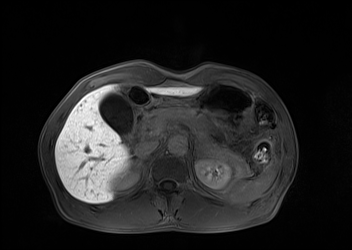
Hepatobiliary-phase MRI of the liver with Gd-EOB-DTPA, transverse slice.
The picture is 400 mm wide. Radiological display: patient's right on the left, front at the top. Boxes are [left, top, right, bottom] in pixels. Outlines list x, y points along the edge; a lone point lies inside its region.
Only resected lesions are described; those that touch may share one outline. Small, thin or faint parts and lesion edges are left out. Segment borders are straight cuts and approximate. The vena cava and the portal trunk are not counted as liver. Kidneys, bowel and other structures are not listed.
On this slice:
- Liver: [55, 85, 127, 202] and [147, 87, 198, 95]
- Spleen: outline 269,170 275,171 275,174 273,175 271,184 268,186 267,189 257,194 251,200 232,200 230,193 238,183 255,181 257,178 259,178 262,174
- Right paraspinal musculature: [94, 193, 165, 227]
- Left paraspinal musculature: [172, 189, 250, 226]